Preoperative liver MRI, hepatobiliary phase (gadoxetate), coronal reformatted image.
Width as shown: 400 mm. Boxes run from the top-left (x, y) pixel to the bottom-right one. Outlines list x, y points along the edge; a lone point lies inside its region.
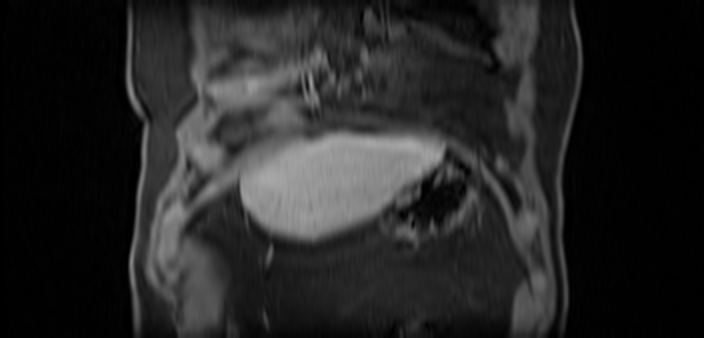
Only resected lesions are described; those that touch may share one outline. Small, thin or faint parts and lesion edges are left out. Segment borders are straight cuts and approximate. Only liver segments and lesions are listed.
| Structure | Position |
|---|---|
| Couinaud segment III | (322, 183) |
This slice passes through no resected lesion.